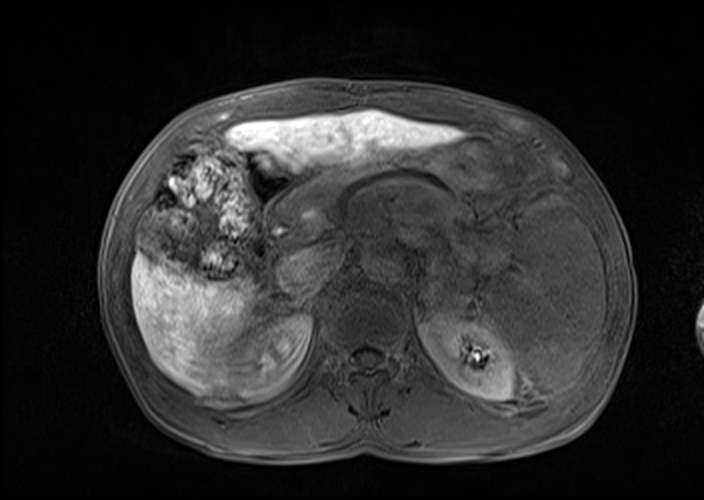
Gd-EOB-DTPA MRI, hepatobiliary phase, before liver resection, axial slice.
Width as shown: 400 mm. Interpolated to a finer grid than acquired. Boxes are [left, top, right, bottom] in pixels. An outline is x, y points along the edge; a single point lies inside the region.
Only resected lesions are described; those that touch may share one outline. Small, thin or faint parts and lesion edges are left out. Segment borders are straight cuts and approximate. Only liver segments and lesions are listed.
Segment 3 lies at outline 368,108 379,108 410,120 451,126 467,132 467,137 419,149 376,149 365,159 353,163 314,165 305,171 292,171 267,151 238,151 224,139 226,130 242,120 299,118 308,114. Segment 5 lies at outline 134,248 172,272 193,274 212,282 243,280 251,303 138,323 132,301. Segment 6 occupies outline 248,304 255,311 235,334 219,366 215,393 211,397 200,397 174,381 152,359 140,335 140,324 144,322.
This slice passes through no resected lesion.